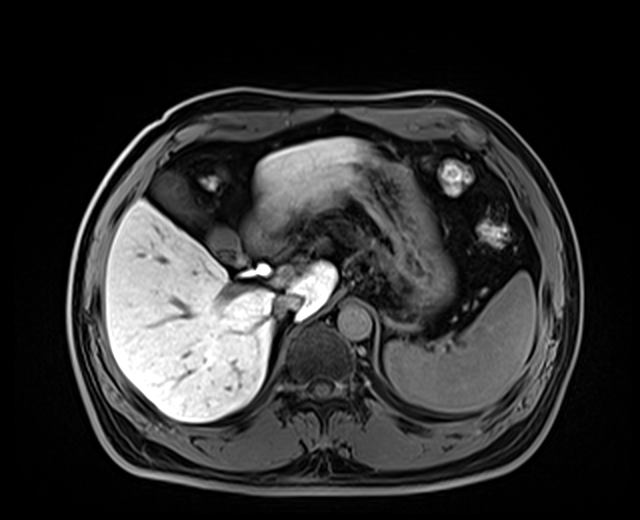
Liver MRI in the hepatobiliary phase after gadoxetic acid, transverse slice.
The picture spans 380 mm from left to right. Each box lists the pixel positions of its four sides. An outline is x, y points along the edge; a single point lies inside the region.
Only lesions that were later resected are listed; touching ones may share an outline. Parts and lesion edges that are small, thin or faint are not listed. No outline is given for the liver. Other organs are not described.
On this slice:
- Spleen: outline (518, 276) (527, 278) (531, 286) (533, 335) (521, 367) (493, 399) (476, 403) (475, 407) (446, 409) (414, 401) (394, 385) (386, 359) (392, 342) (419, 346) (420, 350) (428, 352) (453, 350)